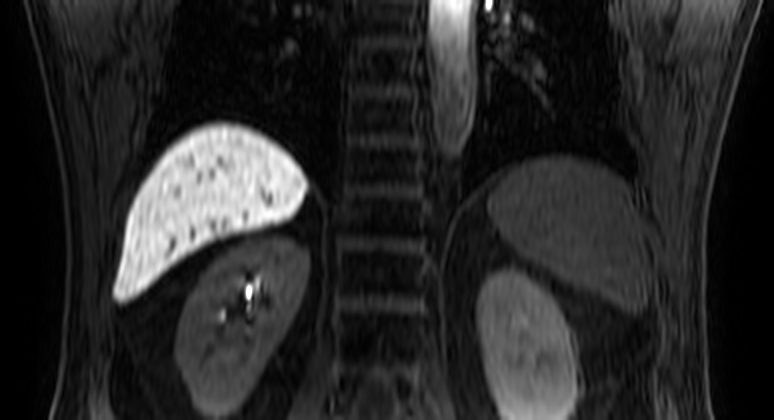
Gd-EOB-DTPA MRI, hepatobiliary phase, before liver resection, coronal reformat.
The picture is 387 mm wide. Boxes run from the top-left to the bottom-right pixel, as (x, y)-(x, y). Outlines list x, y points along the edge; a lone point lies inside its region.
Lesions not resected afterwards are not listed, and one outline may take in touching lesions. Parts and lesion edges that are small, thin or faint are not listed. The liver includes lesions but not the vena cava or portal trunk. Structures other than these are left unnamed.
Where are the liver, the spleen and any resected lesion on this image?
The liver occupies outline (215, 124) (248, 128) (278, 144) (307, 181) (299, 206) (272, 223) (209, 239) (166, 271) (159, 271) (138, 291) (119, 299) (114, 294) (114, 281) (124, 225) (142, 190) (144, 177) (161, 152) (185, 136). The spleen occupies (488, 160)-(651, 311).
No resected lesion lies on this slice.